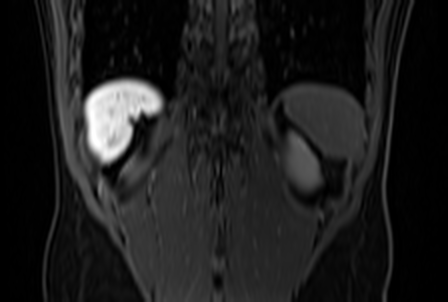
Preoperative liver MRI, hepatobiliary phase (gadoxetate), coronal reconstruction from the axial series.
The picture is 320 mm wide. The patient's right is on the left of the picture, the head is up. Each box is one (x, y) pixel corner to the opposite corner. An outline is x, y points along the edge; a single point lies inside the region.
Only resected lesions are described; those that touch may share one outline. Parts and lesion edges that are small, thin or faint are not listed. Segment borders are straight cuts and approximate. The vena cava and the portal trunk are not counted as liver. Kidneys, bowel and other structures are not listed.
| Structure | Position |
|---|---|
| liver | outline 116,80 137,80 139,84 152,88 159,97 159,112 145,112 143,116 139,116 137,124 131,127 127,145 115,158 102,158 90,145 86,106 88,97 97,88 103,84 114,84 |
| spleen | outline 293,88 334,88 342,96 351,97 351,103 357,106 359,114 357,124 363,127 359,135 361,141 352,154 325,154 312,141 308,131 292,116 288,116 290,106 284,93 291,92 |
| focal liver lesion | outline 131,113 134,113 135,114 135,116 137,118 137,124 136,125 131,125 130,124 130,122 126,120 126,118 127,117 129,117; located in segment VI, extending into segment VII; 10 mm across on this slice; hypointense relative to the liver |